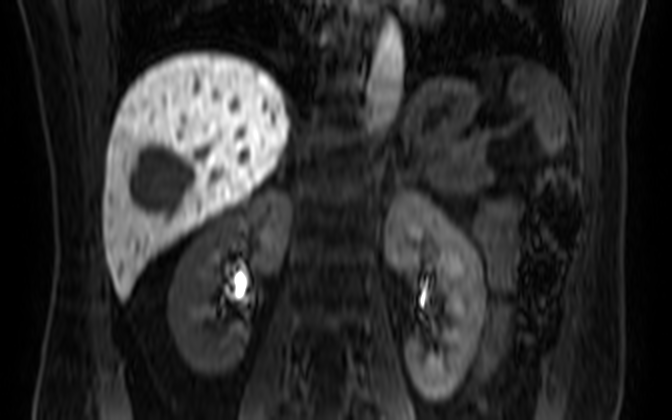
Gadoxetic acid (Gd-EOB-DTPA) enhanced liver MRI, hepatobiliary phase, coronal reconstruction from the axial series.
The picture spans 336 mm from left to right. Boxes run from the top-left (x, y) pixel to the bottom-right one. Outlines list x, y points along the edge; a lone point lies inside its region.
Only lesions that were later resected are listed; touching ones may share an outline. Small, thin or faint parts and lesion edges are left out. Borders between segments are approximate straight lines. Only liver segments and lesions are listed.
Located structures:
- Segment V: outline 110,148 177,148 175,158 179,162 162,175 147,175 144,183 104,191
- Segment VI: outline 178,148 279,148 279,154 271,170 246,195 207,215 155,251 121,299 104,238 104,192 144,184 147,176 170,172 180,162 176,158
- Segment VII: outline 193,52 236,56 273,81 287,117 280,147 186,147 182,125 196,122 190,113 198,105 187,103 180,90 188,85 184,61 176,56
- Segment VIII: outline 175,56 183,61 187,85 179,90 185,93 187,104 197,105 189,113 195,122 181,125 181,134 187,137 183,141 185,147 110,147 116,117 130,89 151,68
- Focal liver lesion: outline 153,140 172,144 171,150 185,164 194,164 197,173 195,182 170,215 141,215 130,202 126,177 140,149; located in segment VI, partly also segment V; measuring 40 mm on this slice; hypointense to the surrounding liver